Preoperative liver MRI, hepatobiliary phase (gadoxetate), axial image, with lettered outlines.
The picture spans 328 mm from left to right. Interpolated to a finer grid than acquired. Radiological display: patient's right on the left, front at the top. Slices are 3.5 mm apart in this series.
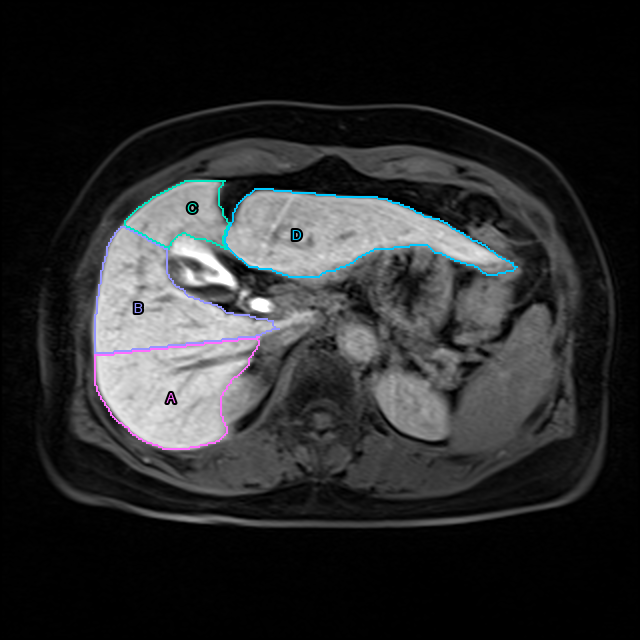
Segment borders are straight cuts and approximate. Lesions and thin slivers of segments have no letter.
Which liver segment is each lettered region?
A: segment 6
B: segment 5
C: segment 4
D: segment 3